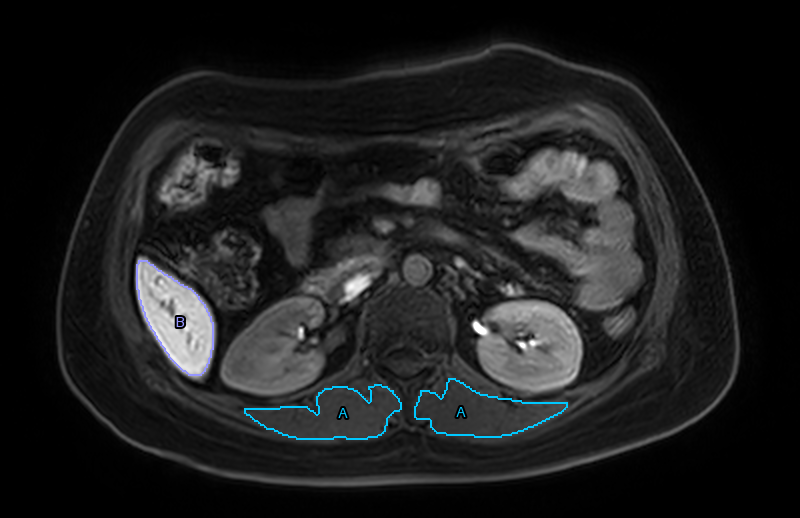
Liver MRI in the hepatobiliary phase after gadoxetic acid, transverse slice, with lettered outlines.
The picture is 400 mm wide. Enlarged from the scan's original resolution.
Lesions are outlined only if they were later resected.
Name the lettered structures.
A: paraspinal muscle group
B: liver